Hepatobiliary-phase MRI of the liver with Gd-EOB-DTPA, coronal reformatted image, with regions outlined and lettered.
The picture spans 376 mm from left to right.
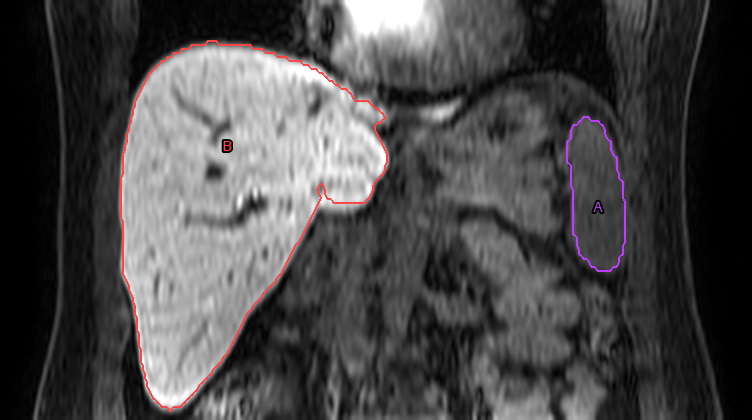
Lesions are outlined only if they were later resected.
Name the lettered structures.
A: spleen
B: liver